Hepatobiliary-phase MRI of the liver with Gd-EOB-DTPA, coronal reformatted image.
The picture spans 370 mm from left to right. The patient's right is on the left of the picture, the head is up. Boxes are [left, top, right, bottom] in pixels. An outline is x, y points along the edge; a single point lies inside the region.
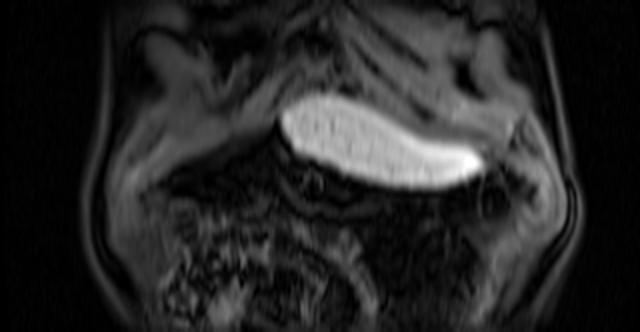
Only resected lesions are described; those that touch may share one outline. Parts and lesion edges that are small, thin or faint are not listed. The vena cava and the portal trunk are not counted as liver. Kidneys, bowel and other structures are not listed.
{"liver": "outline 317,93 334,93 349,104 364,104 423,145 458,145 460,150 470,150 477,162 475,169 469,175 457,175 454,181 444,181 442,186 385,186 383,181 369,181 366,175 350,175 317,155 301,155 286,133 284,115 293,104 314,99"}
No lesion that was later resected is cut by this slice.